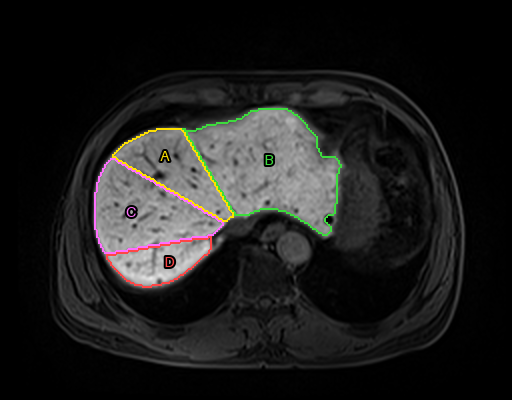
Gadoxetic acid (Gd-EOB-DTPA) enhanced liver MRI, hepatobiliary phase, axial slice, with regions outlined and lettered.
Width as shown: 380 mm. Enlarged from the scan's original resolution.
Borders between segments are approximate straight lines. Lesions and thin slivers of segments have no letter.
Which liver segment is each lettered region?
A: Couinaud segment IV
B: Couinaud segment II
C: Couinaud segment VIII
D: Couinaud segment VII